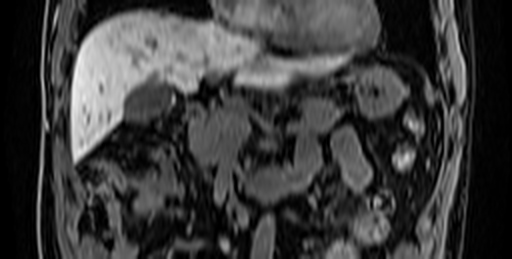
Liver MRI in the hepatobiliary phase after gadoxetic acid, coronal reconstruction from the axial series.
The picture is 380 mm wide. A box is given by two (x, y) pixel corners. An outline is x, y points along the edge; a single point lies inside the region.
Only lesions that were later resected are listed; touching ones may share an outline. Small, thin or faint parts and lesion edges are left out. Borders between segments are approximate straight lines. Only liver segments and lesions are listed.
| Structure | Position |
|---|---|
| segment 2 | outline (216, 28) (222, 28) (232, 36) (252, 40) (259, 51) (267, 57) (283, 57) (285, 61) (292, 61) (294, 57) (328, 57) (330, 53) (339, 53) (345, 59) (330, 72) (295, 72) (292, 76) (236, 76) (234, 72) (214, 72) |
| segment 3 | outline (235, 77) (289, 77) (289, 79) (286, 84) (281, 84) (278, 88) (255, 88) (252, 84) (237, 84) |
| segment 4 | outline (178, 16) (184, 16) (186, 20) (198, 20) (200, 24) (215, 25) (213, 72) (205, 72) (192, 92) (183, 92) (176, 84) (170, 83) (170, 69) (176, 59) (176, 53) (180, 51) (182, 39) (182, 33) (178, 31) |
| segment 5 | outline (74, 77) (171, 77) (171, 79) (147, 80) (144, 84) (137, 84) (134, 88) (131, 88) (123, 98) (121, 120) (113, 128) (109, 128) (100, 141) (96, 141) (82, 157) (75, 161) (72, 156) (72, 122) (70, 120) |
| segment 8 | outline (133, 8) (148, 8) (151, 12) (177, 16) (181, 39) (169, 69) (171, 76) (74, 76) (78, 53) (88, 33) (103, 20) |
No resected lesion lies on this slice.